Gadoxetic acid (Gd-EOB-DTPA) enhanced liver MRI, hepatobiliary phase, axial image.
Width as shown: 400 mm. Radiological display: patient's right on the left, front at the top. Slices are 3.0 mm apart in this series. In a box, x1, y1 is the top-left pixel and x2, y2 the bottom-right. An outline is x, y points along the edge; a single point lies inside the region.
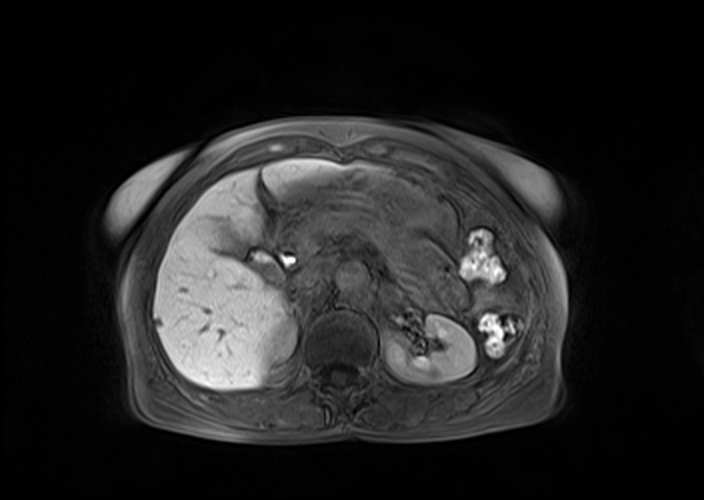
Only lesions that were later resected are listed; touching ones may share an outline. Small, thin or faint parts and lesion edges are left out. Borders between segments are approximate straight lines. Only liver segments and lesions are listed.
Segment III: (284, 173). Segment IV lies at (232, 200). Segment V lies at (194, 284). Segment VI: (230, 352).